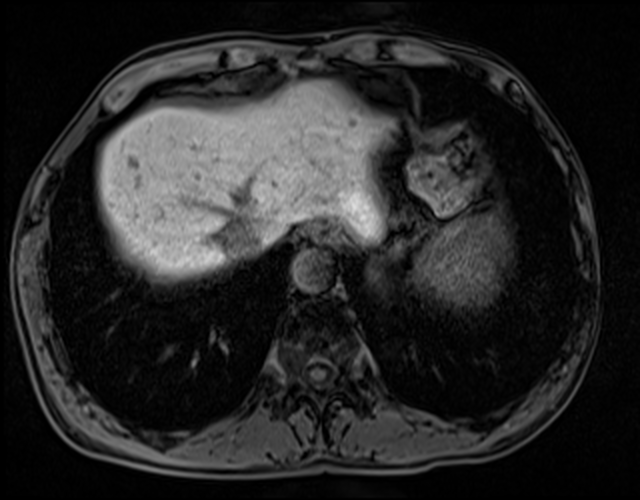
Liver MRI in the hepatobiliary phase after gadoxetic acid, axial image.
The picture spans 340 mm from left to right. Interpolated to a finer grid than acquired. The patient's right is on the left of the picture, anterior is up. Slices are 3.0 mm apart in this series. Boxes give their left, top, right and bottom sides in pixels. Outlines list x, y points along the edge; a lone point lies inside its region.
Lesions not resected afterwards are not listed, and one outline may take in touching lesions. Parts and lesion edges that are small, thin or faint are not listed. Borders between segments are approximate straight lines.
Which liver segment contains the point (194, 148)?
Couinaud segment IV.
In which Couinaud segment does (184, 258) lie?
Couinaud segment VII.
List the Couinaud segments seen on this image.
Couinaud segments I, II, IV, VII and VIII.